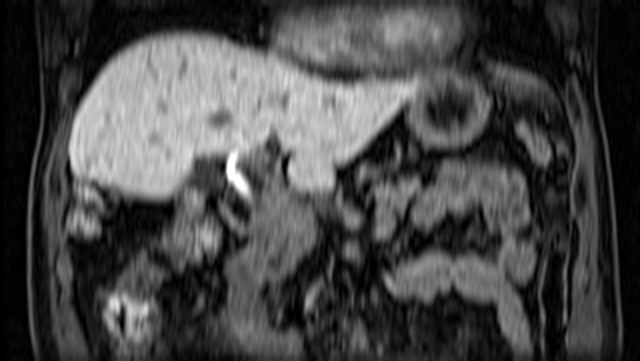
Hepatobiliary-phase MRI of the liver with Gd-EOB-DTPA, coronal reconstruction from the axial series.
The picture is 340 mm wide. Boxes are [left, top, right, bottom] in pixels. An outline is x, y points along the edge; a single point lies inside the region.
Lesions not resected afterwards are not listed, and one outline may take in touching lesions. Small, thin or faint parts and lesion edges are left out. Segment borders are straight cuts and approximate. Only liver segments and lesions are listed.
Segment I occupies outline 289,158 332,158 331,167 337,176 333,190 297,191 294,185 288,184. Segment II: outline 294,68 320,73 323,79 420,79 421,83 405,97 399,111 393,114 393,122 387,123 372,140 276,140 280,119 288,105 286,91 294,83. Segment III occupies outline 280,141 369,141 369,145 364,157 353,157 346,168 335,169 332,157 292,157 290,151 282,150. Segment IV occupies outline 230,40 233,45 242,45 245,51 264,51 267,56 280,56 283,62 293,63 293,83 285,91 287,105 279,119 275,140 267,140 264,146 255,146 252,151 232,151 230,145. Segment V: outline 70,158 187,158 191,165 189,173 198,175 199,179 186,191 169,196 166,202 155,202 152,196 133,196 122,185 103,185 100,179 72,179. Segment VIII occupies outline 151,34 220,34 222,39 229,40 231,151 203,151 200,157 70,157 68,136 82,97 113,56 124,51 127,45 134,45 137,39 149,39.